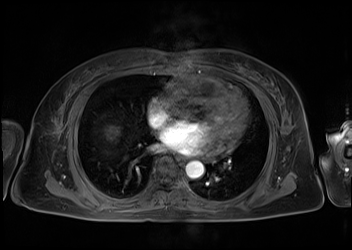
Liver MRI in the hepatobiliary phase after gadoxetic acid, axial slice.
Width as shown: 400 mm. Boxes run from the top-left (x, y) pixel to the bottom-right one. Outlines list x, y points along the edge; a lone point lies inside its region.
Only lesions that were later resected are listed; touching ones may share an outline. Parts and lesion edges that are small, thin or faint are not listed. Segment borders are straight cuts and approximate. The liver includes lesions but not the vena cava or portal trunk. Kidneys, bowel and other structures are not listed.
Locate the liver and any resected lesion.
Liver: (106, 126) to (121, 143).
No lesion that was later resected is cut by this slice.